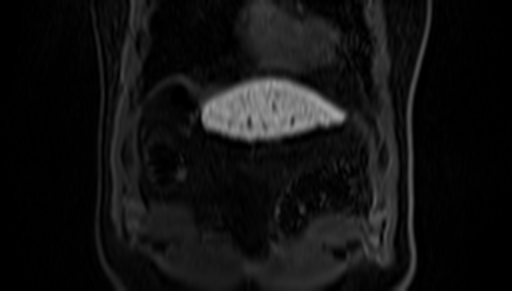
Gd-EOB-DTPA MRI, hepatobiliary phase, before liver resection, coronal reformat.
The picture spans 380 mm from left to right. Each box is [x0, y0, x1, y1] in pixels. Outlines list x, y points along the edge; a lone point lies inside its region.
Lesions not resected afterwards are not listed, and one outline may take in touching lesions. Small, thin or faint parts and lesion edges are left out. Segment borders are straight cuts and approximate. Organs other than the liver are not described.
S2 is seen at outline 266,77 292,81 295,85 310,89 315,96 222,96 237,85 244,85 247,81 264,81. S3: outline 213,97 320,97 343,116 333,124 315,124 301,132 255,136 253,140 246,140 244,136 228,136 226,132 206,128 202,110.
No resected lesion lies on this slice.